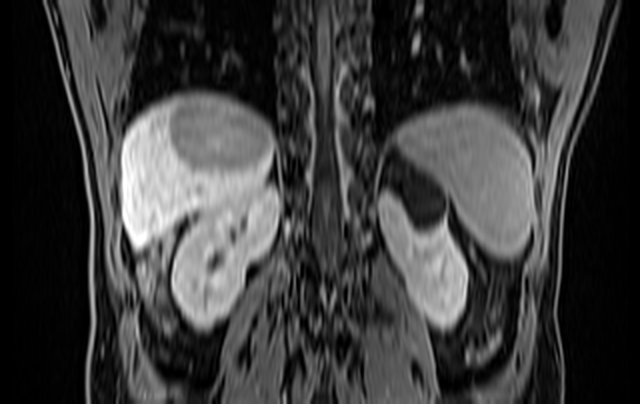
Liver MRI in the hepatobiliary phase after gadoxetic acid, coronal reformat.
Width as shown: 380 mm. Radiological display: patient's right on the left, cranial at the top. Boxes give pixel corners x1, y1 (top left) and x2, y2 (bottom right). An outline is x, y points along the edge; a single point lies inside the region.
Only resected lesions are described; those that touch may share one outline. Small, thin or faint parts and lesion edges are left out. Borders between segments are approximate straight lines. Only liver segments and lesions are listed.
Segment 6 lies at (152, 202). Segment 7 is seen at (196, 132). The focal liver lesion occupies x1=168 y1=91 x2=271 y2=176, in segment 7, longest diameter 65 mm here, hypointense to the surrounding liver.